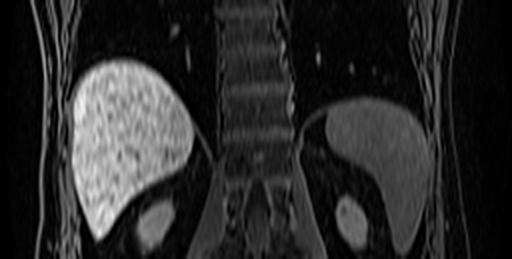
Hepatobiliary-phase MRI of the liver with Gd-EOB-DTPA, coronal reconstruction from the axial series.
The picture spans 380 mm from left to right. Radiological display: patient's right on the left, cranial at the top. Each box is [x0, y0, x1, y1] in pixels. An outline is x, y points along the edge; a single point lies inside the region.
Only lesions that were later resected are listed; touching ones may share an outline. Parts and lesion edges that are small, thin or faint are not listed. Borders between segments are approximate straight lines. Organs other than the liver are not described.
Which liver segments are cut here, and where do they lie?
Segment VI is seen at outline 77,121 190,121 193,130 187,160 166,177 145,185 139,193 135,193 115,215 102,238 94,237 76,189 72,154. Segment VII is seen at outline 104,61 135,61 137,65 145,65 147,69 151,69 179,98 189,114 189,120 75,121 74,102 78,90 90,69 94,65 102,65.